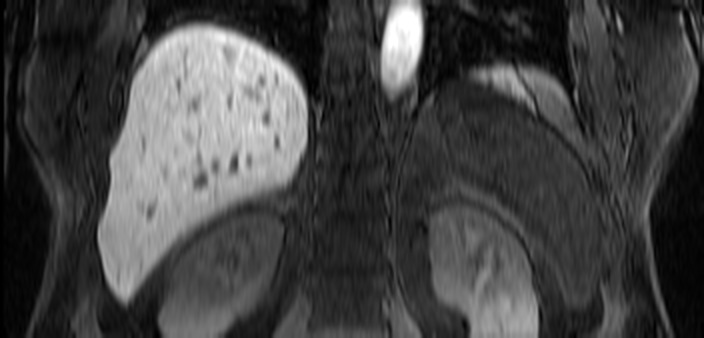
Liver MRI in the hepatobiliary phase after gadoxetic acid, coronal reconstruction from the axial series.
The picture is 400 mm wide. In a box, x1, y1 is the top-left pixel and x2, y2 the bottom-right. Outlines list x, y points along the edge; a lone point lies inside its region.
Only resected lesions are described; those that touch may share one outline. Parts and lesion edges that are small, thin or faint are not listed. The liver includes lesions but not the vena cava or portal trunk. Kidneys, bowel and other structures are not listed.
The liver occupies outline 195,26 250,42 297,75 307,112 307,146 287,194 261,194 258,200 239,200 204,216 161,254 131,291 129,304 121,305 106,283 98,241 112,178 108,159 122,135 130,91 138,70 146,67 146,54. The spleen lies at outline 465,79 518,100 575,159 595,217 595,278 578,305 562,260 552,257 542,228 510,194 502,165 491,163 489,178 478,184 465,184 456,172 440,96.
No lesion that was later resected is cut by this slice.